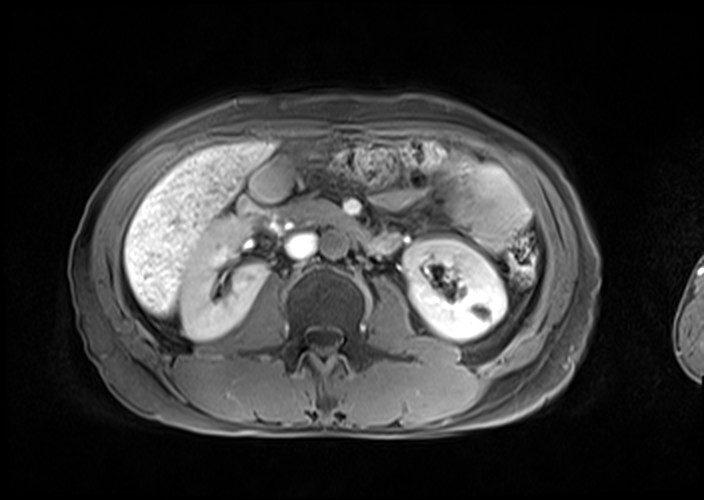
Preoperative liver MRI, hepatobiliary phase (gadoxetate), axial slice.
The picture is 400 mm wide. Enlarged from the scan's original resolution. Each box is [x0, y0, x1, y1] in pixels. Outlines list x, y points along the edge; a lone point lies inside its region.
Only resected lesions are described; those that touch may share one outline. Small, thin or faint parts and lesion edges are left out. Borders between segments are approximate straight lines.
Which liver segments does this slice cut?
S5 and S6.
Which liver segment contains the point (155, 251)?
S6.
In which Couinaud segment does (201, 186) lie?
S5.